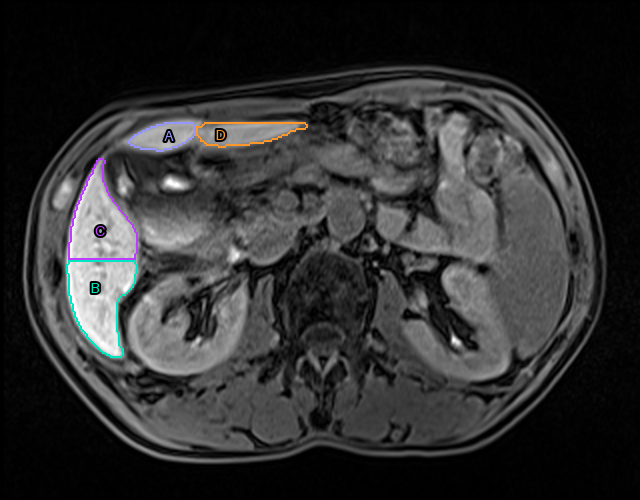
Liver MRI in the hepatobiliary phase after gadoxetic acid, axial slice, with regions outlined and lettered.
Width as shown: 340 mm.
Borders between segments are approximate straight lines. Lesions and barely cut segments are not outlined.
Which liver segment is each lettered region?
A: segment IV
B: segment VI
C: segment V
D: segment III